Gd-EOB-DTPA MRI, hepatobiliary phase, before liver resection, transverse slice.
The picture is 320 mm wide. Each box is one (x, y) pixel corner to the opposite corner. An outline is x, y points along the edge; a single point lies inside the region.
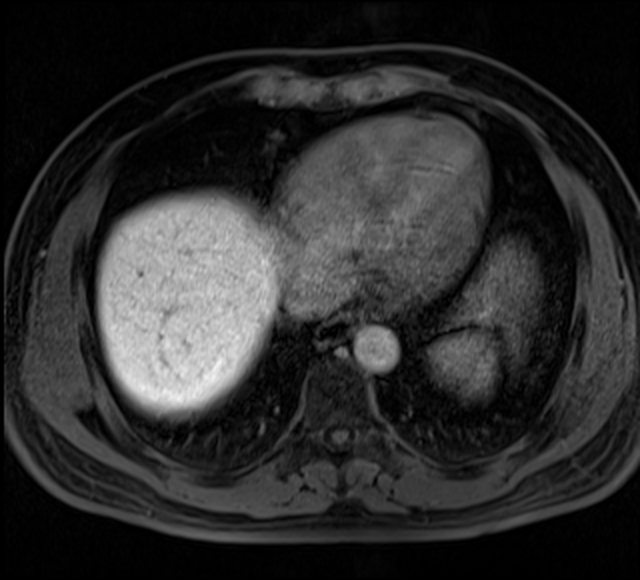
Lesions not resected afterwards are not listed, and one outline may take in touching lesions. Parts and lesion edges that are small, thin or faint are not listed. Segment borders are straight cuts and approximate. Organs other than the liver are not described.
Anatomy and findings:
- Segment 4: outline 178,198 221,198 235,204 251,220 269,250 275,299 146,211 160,202
- Segment 7: outline 254,334 259,337 239,375 217,395 193,407 156,409 144,405 116,375
- Segment 8: outline 142,210 275,300 259,333 123,373 114,371 100,321 100,268 114,232 124,220
No lesion that was later resected is cut by this slice.